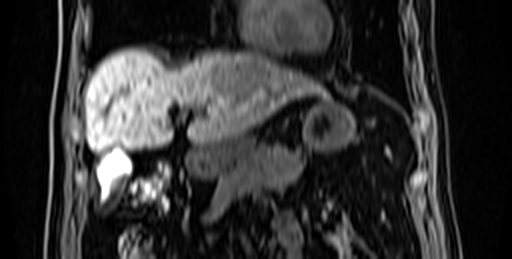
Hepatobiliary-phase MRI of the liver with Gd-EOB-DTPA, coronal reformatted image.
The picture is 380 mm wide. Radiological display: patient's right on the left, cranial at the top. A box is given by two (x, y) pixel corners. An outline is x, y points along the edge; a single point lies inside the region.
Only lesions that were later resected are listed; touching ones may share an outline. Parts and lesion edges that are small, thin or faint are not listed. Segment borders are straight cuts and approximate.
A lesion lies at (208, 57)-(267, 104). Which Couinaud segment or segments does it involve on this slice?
Couinaud segment II.
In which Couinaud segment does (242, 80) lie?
Couinaud segment II.
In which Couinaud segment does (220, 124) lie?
Couinaud segment III.
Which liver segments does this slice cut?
Couinaud segments II, III and IV.
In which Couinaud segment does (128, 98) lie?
Couinaud segment IV.
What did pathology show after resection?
Hepatocellular carcinoma.